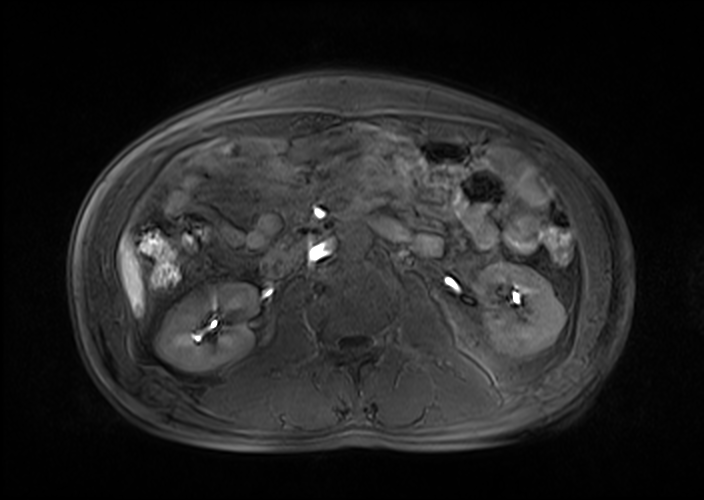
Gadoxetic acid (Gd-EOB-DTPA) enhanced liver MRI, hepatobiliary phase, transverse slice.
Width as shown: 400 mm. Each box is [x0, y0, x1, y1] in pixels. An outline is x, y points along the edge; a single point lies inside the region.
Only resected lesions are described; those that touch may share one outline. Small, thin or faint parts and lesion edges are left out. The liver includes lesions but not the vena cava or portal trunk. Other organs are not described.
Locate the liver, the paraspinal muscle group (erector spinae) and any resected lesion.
The liver occupies [122, 244, 141, 309]. The right paraspinal muscle group (erector spinae) lies at (293, 403). Left paraspinal muscle group (erector spinae): (420, 394).
No lesion that was later resected is cut by this slice.